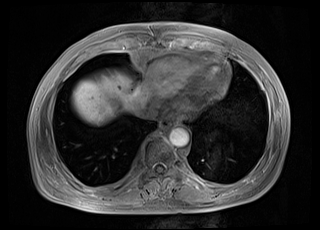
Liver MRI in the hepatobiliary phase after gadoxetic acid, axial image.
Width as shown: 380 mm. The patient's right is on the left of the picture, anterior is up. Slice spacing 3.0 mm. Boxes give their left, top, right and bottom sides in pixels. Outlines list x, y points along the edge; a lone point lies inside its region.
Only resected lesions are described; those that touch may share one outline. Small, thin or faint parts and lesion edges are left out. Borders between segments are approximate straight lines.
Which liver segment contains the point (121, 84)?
Segment IV.
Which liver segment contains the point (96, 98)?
Segment VIII.
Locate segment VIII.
Outline (96, 80) (101, 80) (123, 95) (135, 104) (135, 107) (131, 110) (122, 109) (112, 116) (82, 116) (78, 112) (74, 103) (74, 91) (81, 82).
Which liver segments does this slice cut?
Segments IV, VII and VIII.